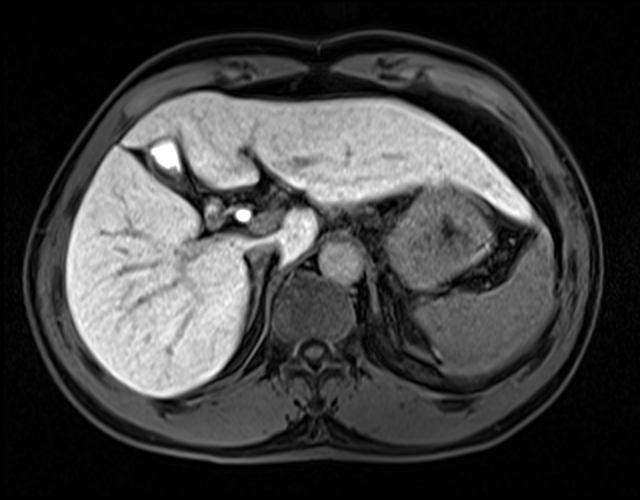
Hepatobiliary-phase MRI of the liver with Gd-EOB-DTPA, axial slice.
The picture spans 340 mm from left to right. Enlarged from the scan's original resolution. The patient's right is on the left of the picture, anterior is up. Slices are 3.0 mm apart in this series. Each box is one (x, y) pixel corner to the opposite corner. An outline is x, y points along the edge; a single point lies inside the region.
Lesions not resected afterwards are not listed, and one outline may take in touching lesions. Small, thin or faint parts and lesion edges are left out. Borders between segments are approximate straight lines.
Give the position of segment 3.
(242, 98) to (531, 219).
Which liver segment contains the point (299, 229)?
Segment 1.
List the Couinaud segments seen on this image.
Segments 1, 3, 4, 5 and 6.
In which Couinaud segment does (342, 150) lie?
Segment 3.